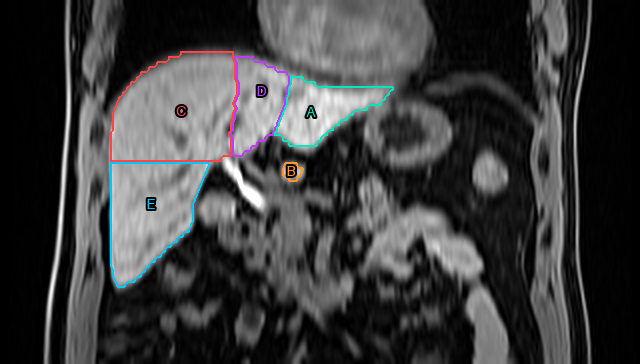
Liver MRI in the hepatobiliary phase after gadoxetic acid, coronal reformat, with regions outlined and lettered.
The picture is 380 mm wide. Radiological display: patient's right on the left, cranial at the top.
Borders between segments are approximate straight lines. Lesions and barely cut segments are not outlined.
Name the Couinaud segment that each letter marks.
A: S2
B: S1
C: S8
D: S4
E: S5